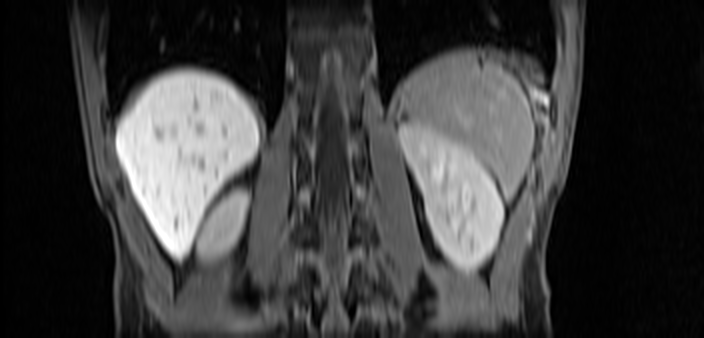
Liver MRI in the hepatobiliary phase after gadoxetic acid, coronal reconstruction from the axial series.
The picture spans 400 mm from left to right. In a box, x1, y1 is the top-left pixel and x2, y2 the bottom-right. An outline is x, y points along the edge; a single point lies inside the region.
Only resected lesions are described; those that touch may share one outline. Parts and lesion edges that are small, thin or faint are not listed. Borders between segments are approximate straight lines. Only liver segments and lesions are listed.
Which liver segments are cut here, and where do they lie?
Segment 6 lies at outline 123,121 255,122 257,146 253,157 230,179 224,179 211,196 199,217 187,252 180,258 175,258 160,241 120,162 116,133. Segment 7 lies at outline 175,69 198,69 201,74 218,74 221,79 226,79 247,101 253,120 124,120 146,85 159,74 172,74.